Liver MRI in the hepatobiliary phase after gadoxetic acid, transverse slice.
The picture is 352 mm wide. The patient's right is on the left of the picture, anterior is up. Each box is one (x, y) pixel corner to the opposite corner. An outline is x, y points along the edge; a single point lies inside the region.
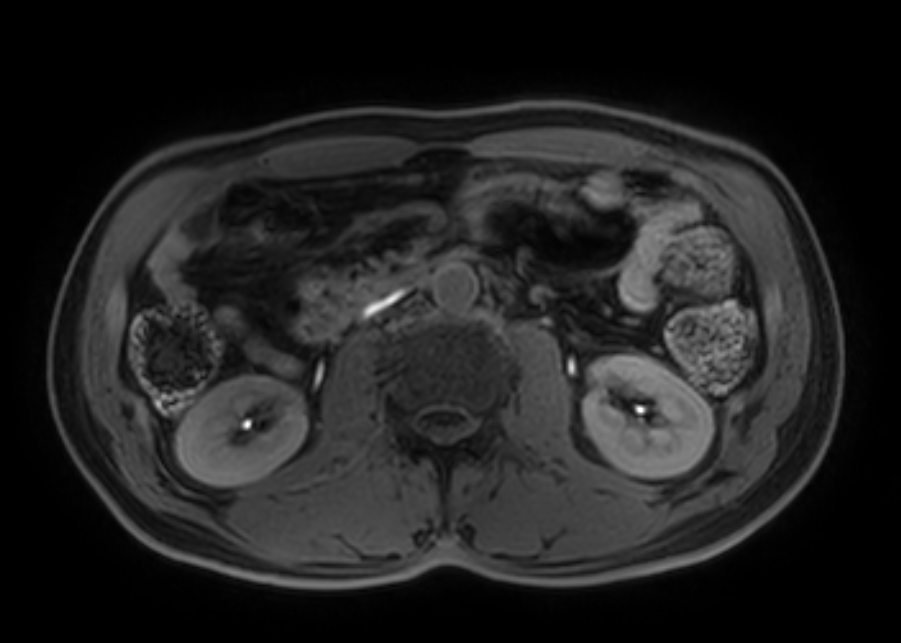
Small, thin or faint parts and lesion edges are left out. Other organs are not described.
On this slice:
- Right back muscle group (paraspinal): outline 426,460 438,472 438,514 425,519 430,527 409,534 414,549 407,553 367,556 339,534 336,540 352,559 293,558 259,546 230,523 241,500 306,492 381,467 404,475
- Left back muscle group (paraspinal): outline 509,462 520,473 546,476 560,485 641,500 656,516 652,528 612,549 580,554 483,550 475,544 478,531 455,502 455,476 463,466 486,478 504,475